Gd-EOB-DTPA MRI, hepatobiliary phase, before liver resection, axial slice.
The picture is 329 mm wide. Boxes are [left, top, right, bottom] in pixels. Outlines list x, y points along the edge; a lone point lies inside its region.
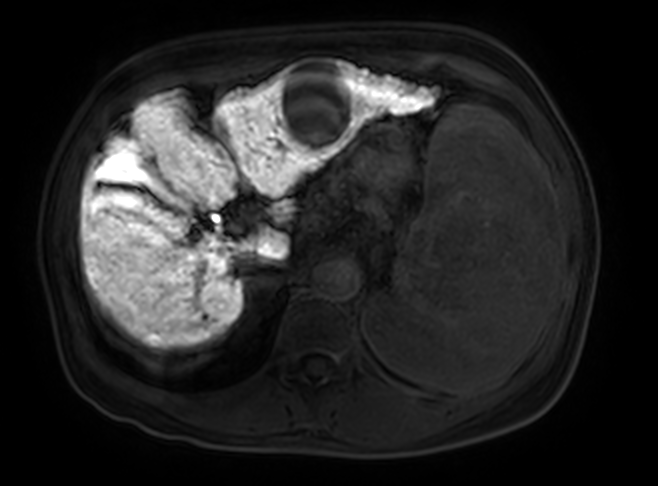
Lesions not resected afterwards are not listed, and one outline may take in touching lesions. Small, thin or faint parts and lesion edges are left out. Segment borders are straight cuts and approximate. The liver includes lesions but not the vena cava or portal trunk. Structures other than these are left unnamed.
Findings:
- Liver: outline 100,184 147,188 158,208 171,212 185,224 172,246 233,244 260,224 267,224 291,232 291,247 277,261 250,253 249,249 227,256 229,271 241,286 243,296 241,313 227,331 189,349 150,347 128,337 118,327 88,283 78,245 78,220 90,194 and outline 306,60 337,60 368,72 409,78 431,88 441,101 419,113 390,113 365,129 360,127 321,169 304,171 283,195 260,193 236,163 241,191 217,209 180,193 126,131 132,112 142,102 160,90 175,88 193,123 223,150 216,131 216,106 230,92 257,90 282,70
- Spleen: outline 460,106 493,112 527,142 553,196 561,277 535,345 511,375 479,389 442,391 414,383 370,349 364,304 369,308 370,300 396,273 404,238 426,211 430,146 442,120
- Right paraspinal muscle group: outline 260,378 273,378 288,394 299,398 307,408 307,417 287,431 236,431 196,421 178,409 182,400 211,400
- Left paraspinal muscle group: outline 364,378 381,380 384,386 443,406 447,421 417,439 395,443 358,443 330,433 318,417 324,394 340,380
- Liver lesion: outline 312,60 327,62 339,70 349,106 345,127 335,139 321,145 298,139 284,115 286,90 294,70; located in segment III; longest diameter 43 mm here; darker than the surrounding parenchyma